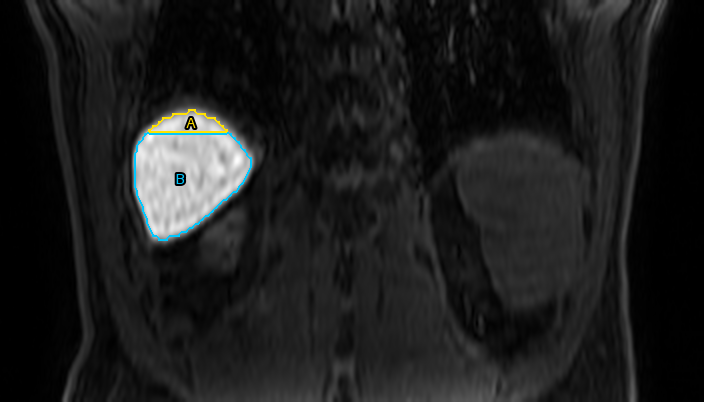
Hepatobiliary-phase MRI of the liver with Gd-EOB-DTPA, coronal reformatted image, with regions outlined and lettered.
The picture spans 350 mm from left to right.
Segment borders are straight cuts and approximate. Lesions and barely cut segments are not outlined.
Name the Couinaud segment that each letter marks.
A: segment 7
B: segment 6